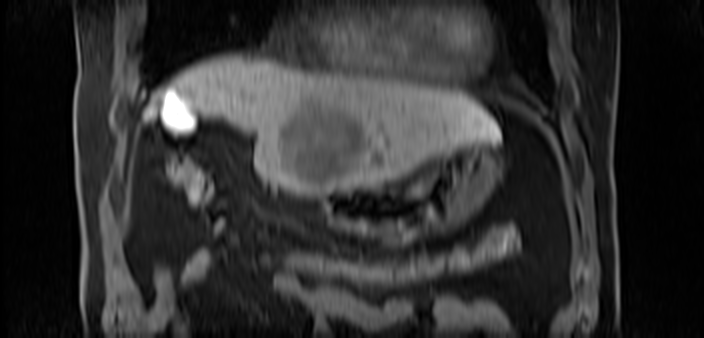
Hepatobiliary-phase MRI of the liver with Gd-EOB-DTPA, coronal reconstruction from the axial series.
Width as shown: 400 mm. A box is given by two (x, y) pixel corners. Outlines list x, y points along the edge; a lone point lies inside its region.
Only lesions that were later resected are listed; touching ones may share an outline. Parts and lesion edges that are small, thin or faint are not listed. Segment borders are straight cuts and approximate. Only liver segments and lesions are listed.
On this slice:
- Segment II: outline (300, 74) (336, 74) (339, 79) (406, 79) (409, 85) (449, 85) (461, 95) (472, 95) (485, 107) (487, 115) (262, 115) (271, 106) (278, 106) (283, 95) (290, 95) (298, 88)
- Segment III: outline (261, 116) (492, 116) (501, 141) (467, 147) (453, 157) (435, 157) (432, 163) (423, 163) (378, 189) (313, 189) (311, 194) (290, 194) (276, 184) (263, 184) (256, 172) (254, 149)
- Segment IV: outline (209, 58) (280, 63) (283, 69) (299, 74) (299, 83) (290, 94) (281, 96) (278, 105) (261, 112) (258, 131) (239, 131) (226, 120) (202, 120) (194, 114) (198, 107) (188, 99) (155, 99) (150, 104) (154, 91) (169, 79)
- Lesion: outline (305, 100) (320, 100) (323, 106) (338, 106) (345, 116) (359, 117) (353, 122) (359, 133) (359, 157) (342, 179) (309, 184) (307, 179) (293, 179) (280, 167) (284, 159) (278, 146) (278, 122) (289, 111) (300, 111); located in segment III, extending into segment II; measuring 53 mm on this slice; hypointense relative to the liver